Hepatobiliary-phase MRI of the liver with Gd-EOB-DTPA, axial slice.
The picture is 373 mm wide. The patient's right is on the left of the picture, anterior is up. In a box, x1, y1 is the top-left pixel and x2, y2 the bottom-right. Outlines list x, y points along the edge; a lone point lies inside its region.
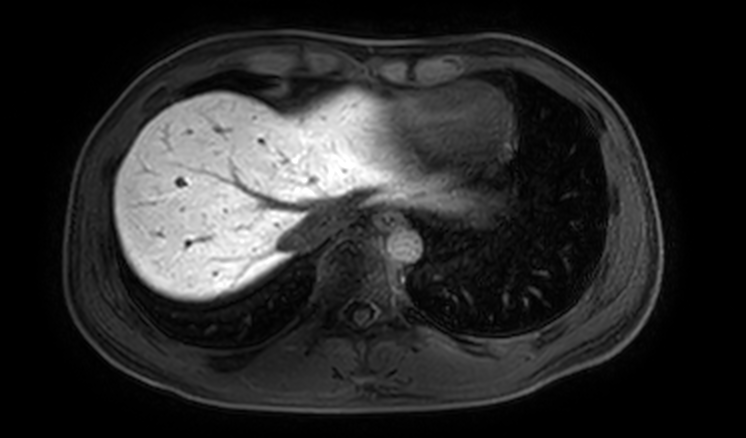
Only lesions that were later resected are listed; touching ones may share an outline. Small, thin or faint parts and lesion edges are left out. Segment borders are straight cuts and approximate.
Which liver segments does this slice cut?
Segments 2, 4, 7 and 8.
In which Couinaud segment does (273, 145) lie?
Segment 4.
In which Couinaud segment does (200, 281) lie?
Segment 7.
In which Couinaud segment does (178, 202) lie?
Segment 8.